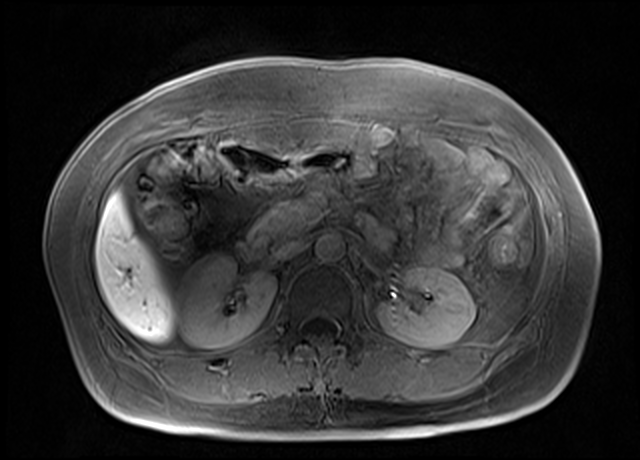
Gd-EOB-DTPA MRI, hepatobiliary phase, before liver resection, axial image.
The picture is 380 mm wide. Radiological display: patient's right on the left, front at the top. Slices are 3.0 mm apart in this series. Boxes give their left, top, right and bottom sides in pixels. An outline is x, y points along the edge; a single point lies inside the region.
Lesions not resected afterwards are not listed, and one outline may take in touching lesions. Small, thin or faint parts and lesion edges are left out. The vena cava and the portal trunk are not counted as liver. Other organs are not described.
Liver: outline (112, 196) (121, 200) (131, 235) (147, 252) (169, 302) (171, 325) (163, 339) (148, 339) (126, 327) (112, 311) (100, 283) (96, 242) (102, 216). The right back muscle group (paraspinal) is seen at outline (254, 352) (275, 352) (284, 366) (299, 358) (311, 370) (309, 383) (305, 387) (296, 387) (289, 395) (262, 397) (248, 393) (245, 397) (208, 397) (184, 389) (166, 373) (168, 366) (201, 366) (212, 372) (223, 372) (238, 358). The left back muscle group (paraspinal) occupies outline (372, 352) (393, 354) (416, 366) (429, 366) (442, 358) (475, 356) (485, 360) (485, 367) (467, 383) (445, 391) (352, 397) (344, 395) (341, 389) (332, 389) (330, 368) (336, 362) (355, 368) (366, 354).